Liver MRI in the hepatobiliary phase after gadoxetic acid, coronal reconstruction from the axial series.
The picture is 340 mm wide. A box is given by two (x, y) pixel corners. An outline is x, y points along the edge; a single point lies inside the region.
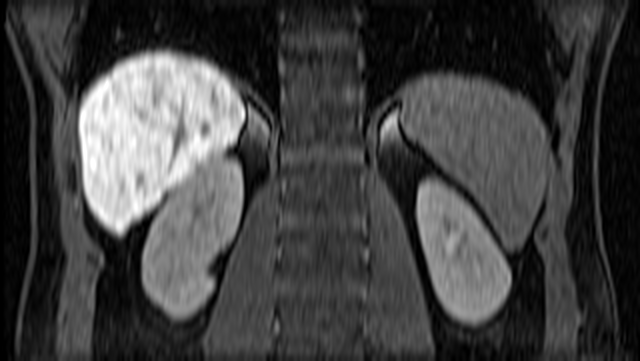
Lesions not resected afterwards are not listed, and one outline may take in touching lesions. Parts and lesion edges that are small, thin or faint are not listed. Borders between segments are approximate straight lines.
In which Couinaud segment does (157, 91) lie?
Segment VII.
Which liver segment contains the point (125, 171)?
Segment VI.
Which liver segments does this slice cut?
Segments VI and VII.